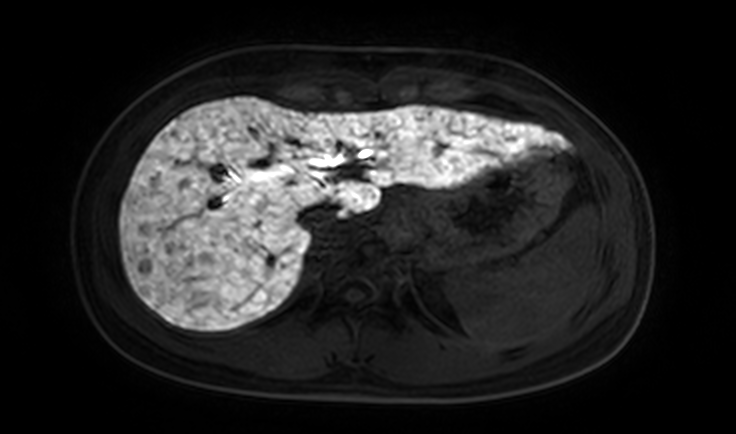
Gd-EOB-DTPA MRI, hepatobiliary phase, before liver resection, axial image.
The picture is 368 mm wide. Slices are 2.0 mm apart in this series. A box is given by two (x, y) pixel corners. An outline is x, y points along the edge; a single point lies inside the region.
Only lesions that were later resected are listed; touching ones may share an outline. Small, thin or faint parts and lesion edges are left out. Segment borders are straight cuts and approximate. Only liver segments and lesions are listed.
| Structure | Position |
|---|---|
| segment I (caudate lobe) | outline (346, 178) (357, 178) (358, 180) (367, 178) (375, 182) (381, 188) (379, 203) (375, 207) (355, 213) (342, 211) (340, 206) (333, 201) (316, 203) (314, 194) (318, 184) (339, 182) |
| segment II (left lateral section, superior) | outline (400, 108) (483, 112) (512, 122) (527, 122) (552, 138) (559, 138) (569, 151) (524, 153) (447, 189) (421, 183) (380, 187) (366, 177) (370, 158) (363, 149) (350, 147) (336, 155) (334, 116) (377, 114) |
| segment IV (left medial section) | outline (232, 98) (271, 102) (300, 114) (333, 116) (335, 157) (325, 172) (327, 181) (318, 183) (312, 193) (210, 105) |
| segment VII (right posterior section, superior) | outline (300, 226) (309, 234) (309, 243) (289, 297) (263, 319) (229, 331) (204, 333) (172, 325) (142, 303) (124, 273) (130, 268) |
| segment VIII (right anterior section, superior) | outline (208, 104) (307, 186) (315, 203) (301, 216) (299, 227) (124, 269) (120, 206) (144, 152) (178, 118) |